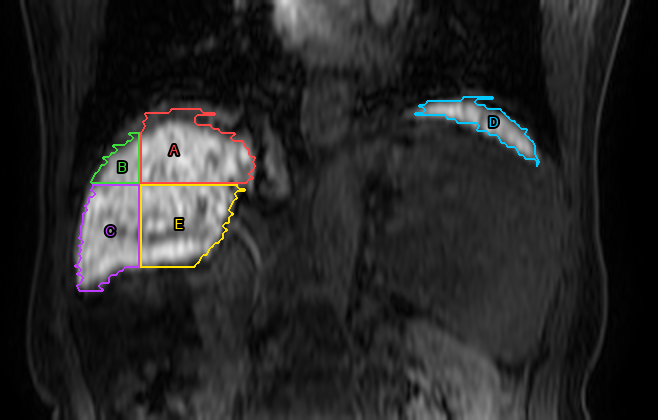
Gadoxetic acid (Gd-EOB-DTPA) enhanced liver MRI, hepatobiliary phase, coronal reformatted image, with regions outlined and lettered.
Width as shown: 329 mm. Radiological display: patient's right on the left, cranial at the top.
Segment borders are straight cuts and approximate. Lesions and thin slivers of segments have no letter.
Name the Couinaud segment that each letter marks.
A: S7
B: S8
C: S5
D: S2
E: S6